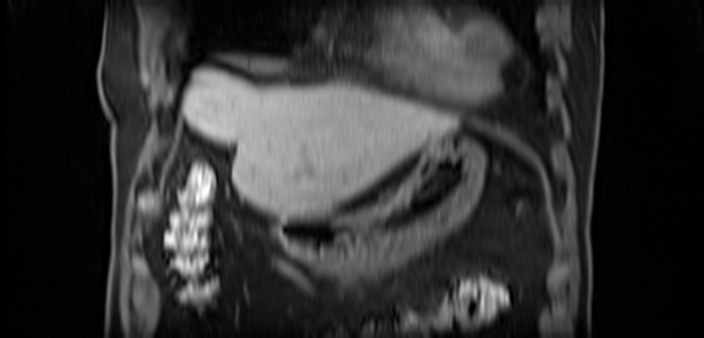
Gd-EOB-DTPA MRI, hepatobiliary phase, before liver resection, coronal reconstruction from the axial series.
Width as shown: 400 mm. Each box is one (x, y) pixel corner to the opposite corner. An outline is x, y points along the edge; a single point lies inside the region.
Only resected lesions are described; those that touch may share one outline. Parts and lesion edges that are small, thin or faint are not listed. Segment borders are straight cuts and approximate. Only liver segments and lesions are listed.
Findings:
- Segment II: outline 322,85 359,85 361,90 388,95 391,100 416,100 431,111 448,111 457,117 457,125 222,126 223,121 259,121 261,116 292,106 295,100 310,100 312,96 302,90 320,90
- Segment III: outline 222,127 449,130 434,142 420,142 352,200 309,210 306,216 275,216 238,194 232,178 238,149
- Segment IV: outline 205,69 232,74 261,90 301,90 311,98 295,99 292,105 283,105 259,120 223,120 221,130 228,142 199,142 200,133 176,112 184,104 182,85 191,74 202,74
No lesion that was later resected is cut by this slice.